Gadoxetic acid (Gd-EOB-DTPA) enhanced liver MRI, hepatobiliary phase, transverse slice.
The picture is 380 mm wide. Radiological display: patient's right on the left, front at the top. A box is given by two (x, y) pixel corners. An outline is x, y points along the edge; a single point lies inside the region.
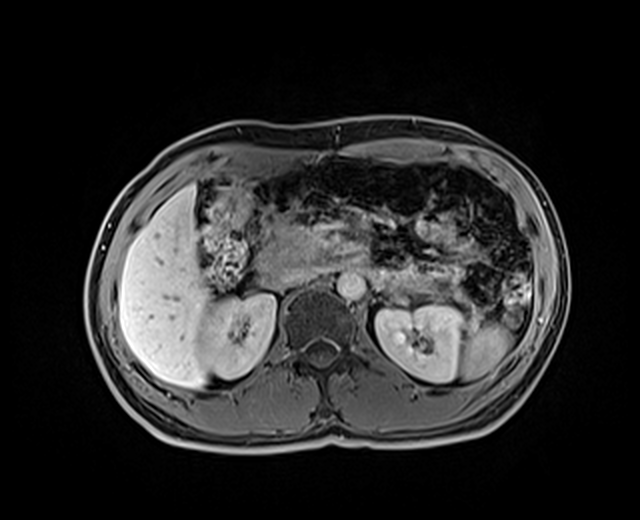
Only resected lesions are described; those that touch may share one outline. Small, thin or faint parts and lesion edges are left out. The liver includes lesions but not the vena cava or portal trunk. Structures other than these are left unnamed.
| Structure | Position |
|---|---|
| liver | outline (190, 182) (197, 188) (193, 200) (193, 241) (203, 290) (203, 305) (197, 312) (191, 343) (195, 346) (195, 367) (203, 378) (201, 387) (182, 387) (154, 375) (130, 349) (120, 327) (118, 309) (118, 290) (132, 242) (154, 214) |
| spleen | outline (488, 326) (503, 328) (511, 336) (511, 345) (483, 375) (466, 379) (464, 377) (466, 346) (470, 345) (476, 334) (485, 330) |
| right paraspinal musculature | outline (282, 370) (287, 370) (290, 378) (311, 376) (317, 384) (317, 403) (309, 412) (309, 423) (305, 427) (273, 431) (218, 429) (208, 427) (194, 417) (194, 402) (209, 402) (216, 398) (233, 402) (240, 394) |
| left paraspinal musculature | outline (342, 372) (347, 372) (352, 378) (358, 374) (385, 378) (394, 386) (409, 390) (414, 398) (445, 398) (459, 394) (461, 407) (427, 425) (389, 429) (356, 427) (342, 417) (330, 399) (328, 380) |